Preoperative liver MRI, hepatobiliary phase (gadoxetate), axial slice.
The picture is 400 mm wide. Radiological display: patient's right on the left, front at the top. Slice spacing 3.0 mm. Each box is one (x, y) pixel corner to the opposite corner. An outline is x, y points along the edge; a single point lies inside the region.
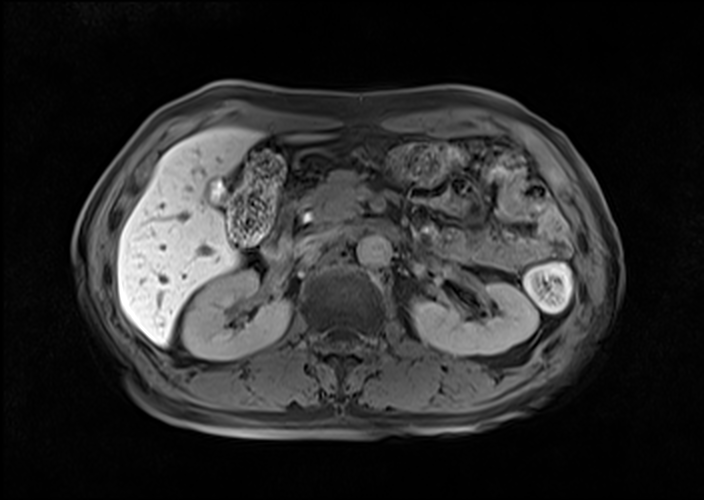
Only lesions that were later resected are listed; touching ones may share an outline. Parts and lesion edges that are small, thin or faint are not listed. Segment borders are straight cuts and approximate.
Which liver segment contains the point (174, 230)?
Segment V.
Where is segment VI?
Outline 222,262 243,263 231,273 224,273 202,283 199,289 185,300 173,320 171,339 167,345 154,343 124,315 120,307 122,290.
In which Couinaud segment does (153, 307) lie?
Segment VI.
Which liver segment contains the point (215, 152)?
Segment IV.
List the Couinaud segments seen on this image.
Segments IV, V and VI.